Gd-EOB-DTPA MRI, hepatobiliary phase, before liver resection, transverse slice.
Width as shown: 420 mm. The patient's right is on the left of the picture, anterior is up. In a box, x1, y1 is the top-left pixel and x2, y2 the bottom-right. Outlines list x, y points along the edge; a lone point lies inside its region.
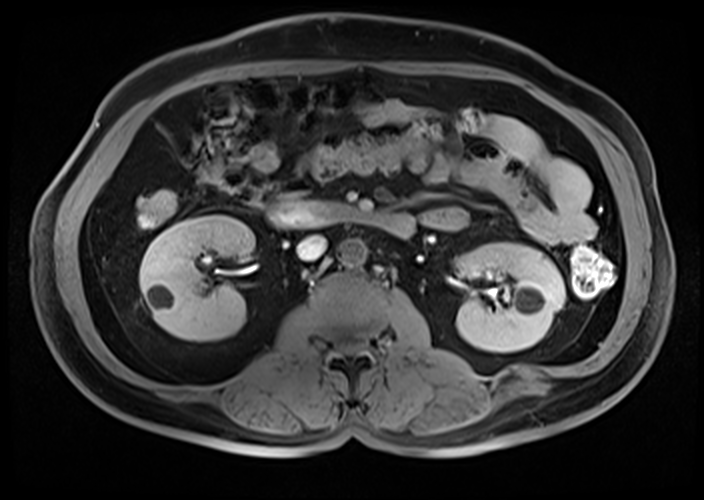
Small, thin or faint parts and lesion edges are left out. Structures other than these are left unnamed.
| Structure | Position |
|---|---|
| right paraspinal muscle group | x1=224 y1=366 x2=345 y2=433 |
| left paraspinal muscle group | x1=360 y1=366 x2=489 y2=431 |